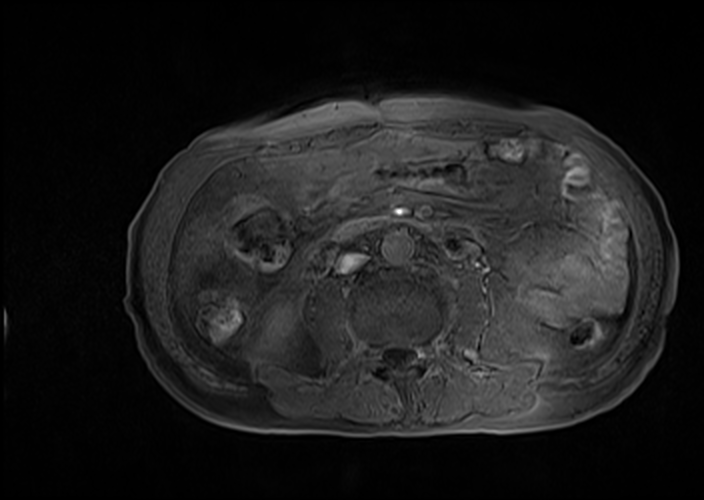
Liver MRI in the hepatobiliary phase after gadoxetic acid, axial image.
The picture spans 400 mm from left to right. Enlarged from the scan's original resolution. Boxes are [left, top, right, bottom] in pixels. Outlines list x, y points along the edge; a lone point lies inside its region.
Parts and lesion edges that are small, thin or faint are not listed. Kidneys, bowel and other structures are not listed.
The right paraspinal muscle group (erector spinae) is seen at (365, 402). The left paraspinal muscle group (erector spinae) lies at (435, 403).